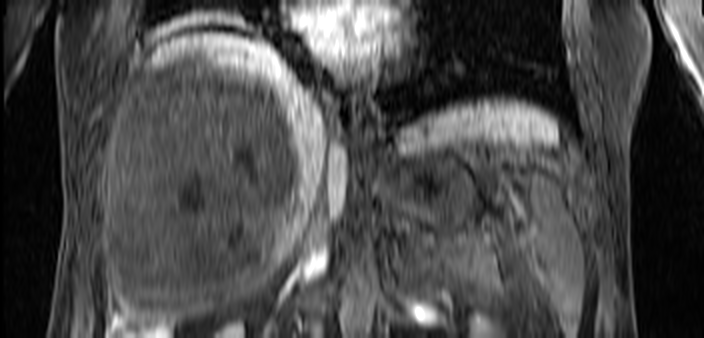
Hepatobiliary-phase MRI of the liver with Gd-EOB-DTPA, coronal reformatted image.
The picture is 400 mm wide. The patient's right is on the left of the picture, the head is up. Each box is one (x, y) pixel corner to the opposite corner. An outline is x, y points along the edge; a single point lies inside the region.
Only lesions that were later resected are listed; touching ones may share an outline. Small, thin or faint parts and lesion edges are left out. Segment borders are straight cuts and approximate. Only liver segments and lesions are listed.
Segment I is seen at outline 330,143 341,143 347,159 345,199 338,216 330,215 328,186 323,179 317,186 317,194 310,211 304,209 302,199 306,194 306,180 314,178 310,170 324,167. Segment II: outline 459,100 534,100 553,117 559,128 559,146 437,147 434,152 401,152 396,146 405,127 418,127 427,116 436,116 439,111 456,111. Segment V is seen at outline 110,180 305,180 305,194 293,199 309,215 289,257 265,276 271,283 245,289 244,300 221,300 210,311 190,311 175,323 173,337 106,337 114,326 102,236. Segment VIII: outline 189,32 236,32 268,42 285,59 325,122 325,157 321,168 309,170 312,179 110,179 108,149 122,91 138,88 130,80 146,67 146,54 159,42. The lesion is seen at box (104, 48) to (299, 337), located in segments V and VIII, 176 mm across on this slice, hypointense to the surrounding liver.